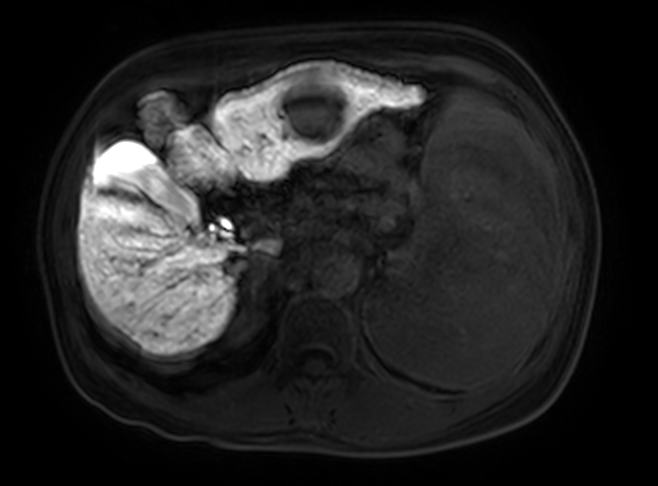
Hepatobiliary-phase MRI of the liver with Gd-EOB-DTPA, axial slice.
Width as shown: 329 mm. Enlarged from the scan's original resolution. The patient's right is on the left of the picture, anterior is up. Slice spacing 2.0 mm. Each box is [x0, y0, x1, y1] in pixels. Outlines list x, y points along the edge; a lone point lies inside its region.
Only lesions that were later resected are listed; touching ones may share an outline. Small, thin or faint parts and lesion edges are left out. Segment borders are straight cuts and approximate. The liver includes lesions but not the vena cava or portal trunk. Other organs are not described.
The liver occupies box [78, 186, 243, 355] and outline 304,62 349,62 415,86 427,101 390,105 360,117 329,155 300,159 275,179 250,177 234,163 231,187 204,189 164,173 158,146 150,143 138,113 140,94 167,92 185,108 189,123 217,142 210,110 222,92 251,90 284,68. Spleen: [368, 102, 563, 389]. The right paraspinal muscle group lies at [176, 372, 307, 429]. The left paraspinal muscle group lies at [326, 378, 451, 441]. The focal liver lesion is seen at [284, 84, 347, 139], located in S3, 33 mm across on this slice, hypointense to the surrounding liver.